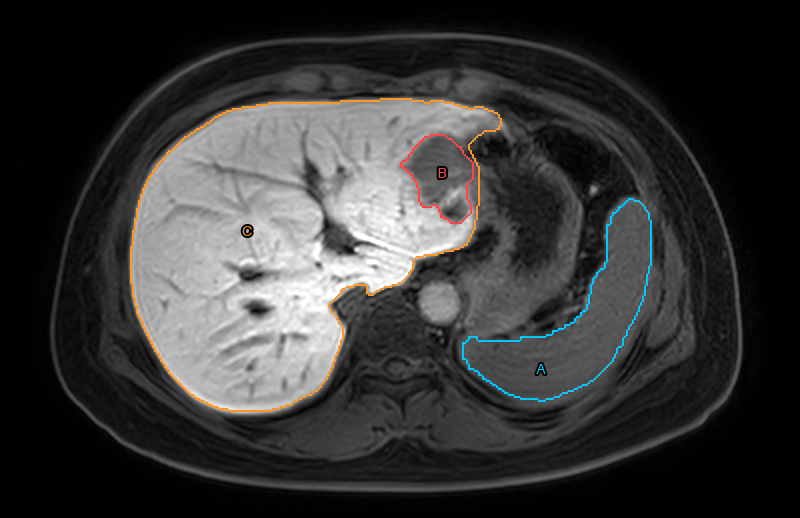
Gadoxetic acid (Gd-EOB-DTPA) enhanced liver MRI, hepatobiliary phase, axial image, with regions outlined and lettered.
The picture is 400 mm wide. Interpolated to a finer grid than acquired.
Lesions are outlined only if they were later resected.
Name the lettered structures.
A: spleen
B: focal liver lesion (later resected)
C: liver